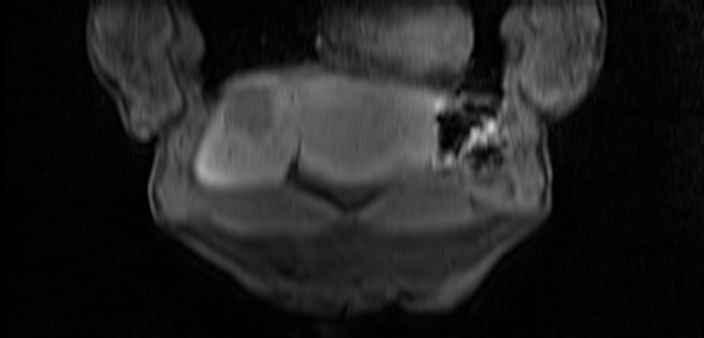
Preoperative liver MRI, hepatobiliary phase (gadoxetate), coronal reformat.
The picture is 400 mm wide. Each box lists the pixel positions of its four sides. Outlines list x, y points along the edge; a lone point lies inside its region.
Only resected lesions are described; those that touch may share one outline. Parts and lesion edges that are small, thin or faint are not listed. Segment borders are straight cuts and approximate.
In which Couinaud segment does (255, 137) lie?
Segment IV (left medial section).
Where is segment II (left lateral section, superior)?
left=316, top=85, right=441, bottom=126.
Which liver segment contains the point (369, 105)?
Segment II (left lateral section, superior).
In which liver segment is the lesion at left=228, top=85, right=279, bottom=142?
Segment IV.
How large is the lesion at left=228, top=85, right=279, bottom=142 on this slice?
About 35 mm.
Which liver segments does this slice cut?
Segments II, III and IV.
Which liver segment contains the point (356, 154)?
Segment III (left lateral section, inferior).